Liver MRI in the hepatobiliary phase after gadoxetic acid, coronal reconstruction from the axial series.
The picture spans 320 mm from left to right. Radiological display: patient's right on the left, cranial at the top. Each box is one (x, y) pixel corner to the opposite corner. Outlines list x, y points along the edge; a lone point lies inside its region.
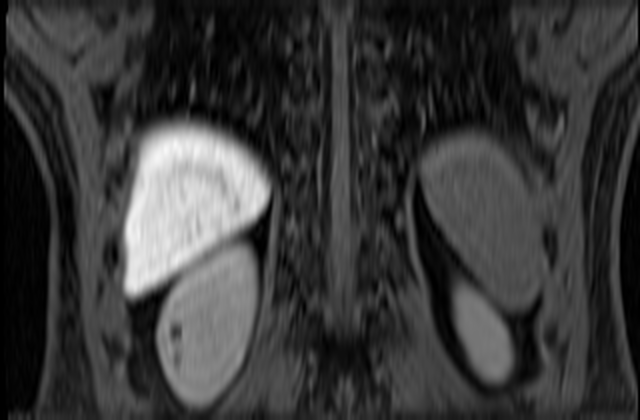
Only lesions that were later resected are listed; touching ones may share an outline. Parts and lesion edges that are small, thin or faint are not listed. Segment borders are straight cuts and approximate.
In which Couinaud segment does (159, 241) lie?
Segment VI.
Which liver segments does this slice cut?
Segments VI and VII.
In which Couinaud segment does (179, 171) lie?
Segment VII.